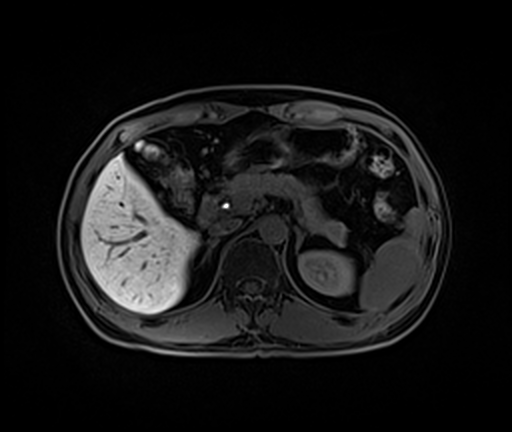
Gadoxetic acid (Gd-EOB-DTPA) enhanced liver MRI, hepatobiliary phase, axial image.
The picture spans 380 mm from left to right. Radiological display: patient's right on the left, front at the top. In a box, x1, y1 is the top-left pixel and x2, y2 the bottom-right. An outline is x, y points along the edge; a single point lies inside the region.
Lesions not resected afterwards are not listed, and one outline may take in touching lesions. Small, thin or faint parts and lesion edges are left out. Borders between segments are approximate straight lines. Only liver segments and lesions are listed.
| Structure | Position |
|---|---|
| segment V | (120, 204) |
| segment VI | (146, 274) |